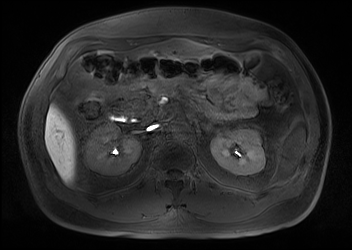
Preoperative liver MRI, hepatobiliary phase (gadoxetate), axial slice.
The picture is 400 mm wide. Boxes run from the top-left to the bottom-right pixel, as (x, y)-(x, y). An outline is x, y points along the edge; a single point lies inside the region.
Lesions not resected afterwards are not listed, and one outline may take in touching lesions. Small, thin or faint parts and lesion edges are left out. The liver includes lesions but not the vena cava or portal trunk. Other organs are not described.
The liver occupies outline (51, 103) (59, 109) (68, 122) (73, 141) (74, 165) (72, 178) (69, 181) (66, 181) (62, 177) (45, 144) (46, 119). The spleen is seen at outline (296, 129) (302, 129) (304, 131) (304, 145) (291, 168) (288, 170) (282, 170) (280, 166) (282, 145) (284, 144) (289, 134). The right paraspinal muscle group (erector spinae) is seen at outline (151, 181) (157, 182) (160, 190) (167, 190) (172, 195) (172, 203) (165, 206) (165, 211) (163, 213) (147, 218) (113, 218) (102, 215) (96, 209) (97, 204) (106, 203) (108, 199) (124, 194) (131, 190) (138, 191). The left paraspinal muscle group (erector spinae) occupies outline (201, 181) (206, 187) (214, 189) (218, 193) (227, 193) (249, 199) (253, 204) (253, 210) (248, 215) (238, 218) (211, 218) (194, 214) (193, 212) (186, 209) (185, 203) (180, 202) (180, 194) (184, 191) (195, 193).
No lesion that was later resected is cut by this slice.